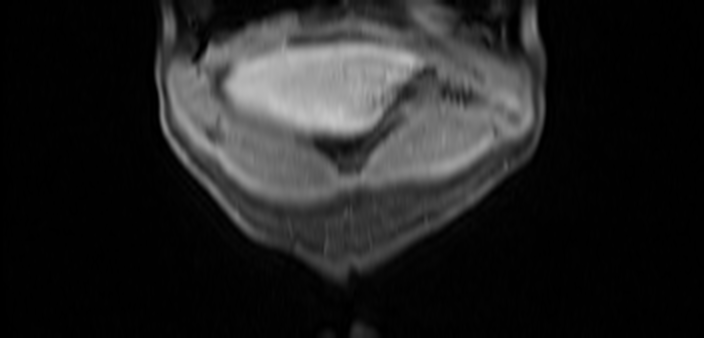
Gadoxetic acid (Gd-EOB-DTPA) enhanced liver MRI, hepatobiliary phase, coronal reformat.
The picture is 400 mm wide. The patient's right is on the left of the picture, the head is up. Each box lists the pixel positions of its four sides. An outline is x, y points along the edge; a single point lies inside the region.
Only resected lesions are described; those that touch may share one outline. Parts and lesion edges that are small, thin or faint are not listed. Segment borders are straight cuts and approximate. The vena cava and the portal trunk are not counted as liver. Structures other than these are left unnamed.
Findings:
- Liver: left=226, top=42, right=413, bottom=136
No resected lesion lies on this slice.